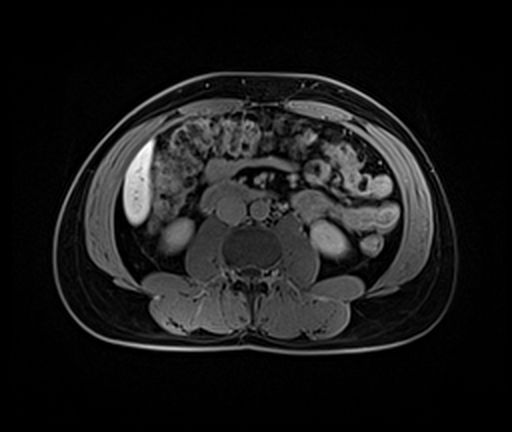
Hepatobiliary-phase MRI of the liver with Gd-EOB-DTPA, axial image.
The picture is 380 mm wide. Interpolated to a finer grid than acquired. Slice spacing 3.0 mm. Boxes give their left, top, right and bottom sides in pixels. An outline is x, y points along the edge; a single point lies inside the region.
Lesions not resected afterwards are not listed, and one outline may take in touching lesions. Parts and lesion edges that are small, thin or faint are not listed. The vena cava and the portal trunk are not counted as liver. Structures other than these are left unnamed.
The liver occupies outline (146, 144) (151, 144) (151, 157) (147, 168) (149, 203) (147, 204) (145, 217) (134, 223) (126, 215) (124, 186) (126, 185) (126, 174) (132, 160). Right paraspinal musculature: outline (214, 290) (226, 294) (235, 292) (243, 296) (247, 308) (243, 325) (238, 325) (231, 331) (214, 331) (200, 325) (184, 329) (181, 333) (172, 333) (160, 325) (150, 311) (150, 304) (164, 294) (197, 298) (207, 296). The left paraspinal musculature lies at outline (268, 294) (291, 298) (302, 306) (313, 306) (316, 302) (343, 302) (349, 308) (349, 319) (341, 329) (327, 337) (318, 337) (309, 331) (300, 331) (297, 335) (276, 335) (264, 327) (264, 318) (260, 313) (260, 302).
No lesion that was later resected is cut by this slice.